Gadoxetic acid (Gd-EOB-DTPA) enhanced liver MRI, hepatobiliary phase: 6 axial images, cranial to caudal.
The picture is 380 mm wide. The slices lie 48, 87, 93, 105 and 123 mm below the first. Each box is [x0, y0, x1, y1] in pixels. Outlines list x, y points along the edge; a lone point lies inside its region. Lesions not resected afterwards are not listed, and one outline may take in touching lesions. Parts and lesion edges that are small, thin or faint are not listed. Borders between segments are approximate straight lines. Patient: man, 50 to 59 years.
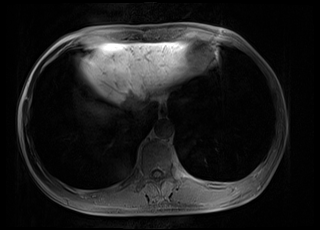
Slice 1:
Shows segments 2, 4 and 8.
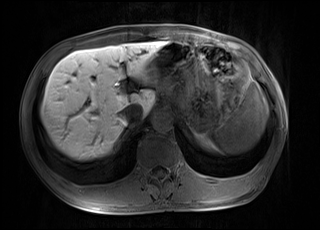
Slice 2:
Shows segments 1, 3, 4, 7 and 8.
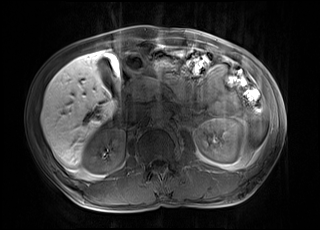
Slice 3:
Shows segments 5 and 6.
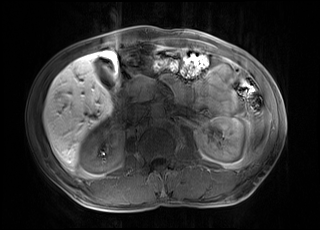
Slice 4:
Shows segments 5 and 6.
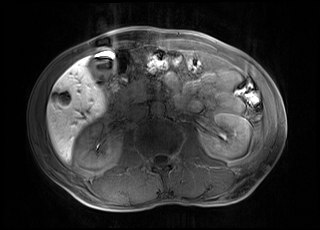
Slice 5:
Shows segments 5 and 6. Focal liver lesion at [51, 90, 71, 109], located in segment 5, longest diameter 28 mm here.
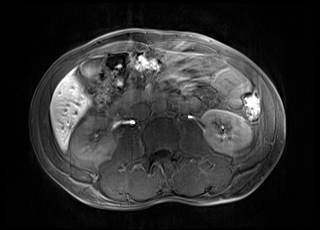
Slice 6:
Shows the liver.
Overall: focal liver lesion in segment 5, up to 28 mm across; later resected. Pathology after resection: solitary necrotic nodules of the liver.